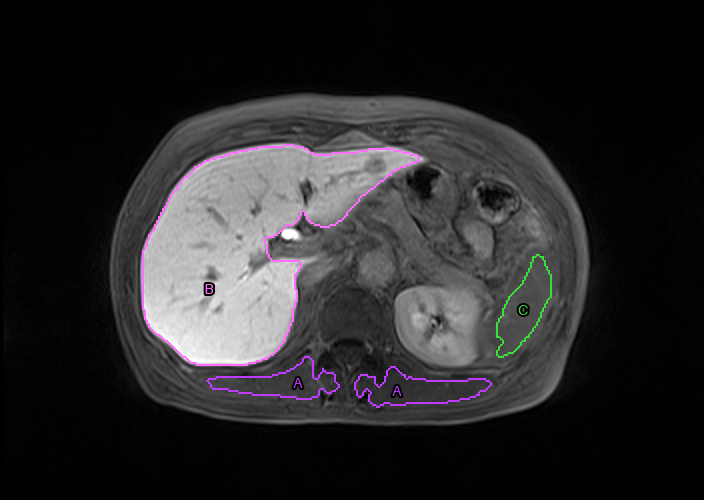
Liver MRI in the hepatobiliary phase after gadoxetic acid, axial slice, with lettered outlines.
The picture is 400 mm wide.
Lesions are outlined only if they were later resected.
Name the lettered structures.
A: paraspinal muscle group (erector spinae)
B: liver
C: spleen